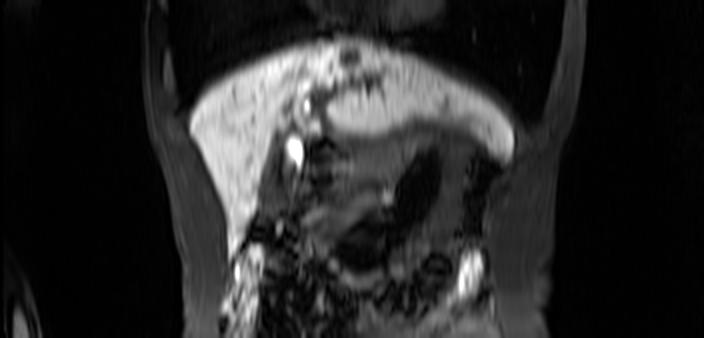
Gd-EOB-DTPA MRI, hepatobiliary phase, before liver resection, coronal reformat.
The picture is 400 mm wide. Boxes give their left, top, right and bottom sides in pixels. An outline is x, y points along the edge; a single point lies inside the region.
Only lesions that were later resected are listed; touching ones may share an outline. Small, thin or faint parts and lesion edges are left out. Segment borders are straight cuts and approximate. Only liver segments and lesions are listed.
On this slice:
- Segment II: (374, 73)
- Segment III: (366, 116)
- Segment IV: (322, 62)
- Segment V: (235, 156)
- Segment VIII: (259, 94)